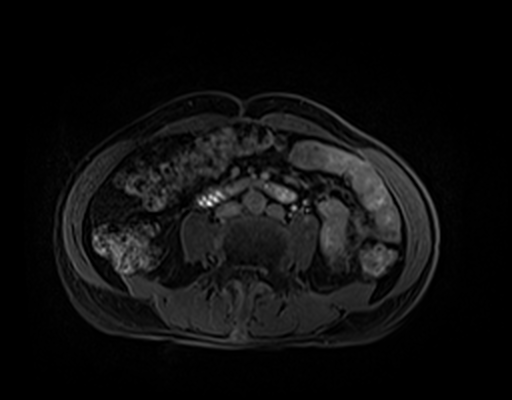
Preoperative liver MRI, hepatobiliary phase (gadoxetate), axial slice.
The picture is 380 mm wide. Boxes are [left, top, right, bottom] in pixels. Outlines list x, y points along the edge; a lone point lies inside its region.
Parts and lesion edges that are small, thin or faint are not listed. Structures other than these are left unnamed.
On this slice:
- Right paraspinal musculature: outline 196,288 205,288 208,300 220,288 231,292 233,329 229,333 170,327 158,313 160,298
- Left paraspinal musculature: outline 294,292 317,294 327,298 339,310 337,321 315,335 252,333 252,318 260,296 277,294 281,298 281,305 277,308 279,316 290,305